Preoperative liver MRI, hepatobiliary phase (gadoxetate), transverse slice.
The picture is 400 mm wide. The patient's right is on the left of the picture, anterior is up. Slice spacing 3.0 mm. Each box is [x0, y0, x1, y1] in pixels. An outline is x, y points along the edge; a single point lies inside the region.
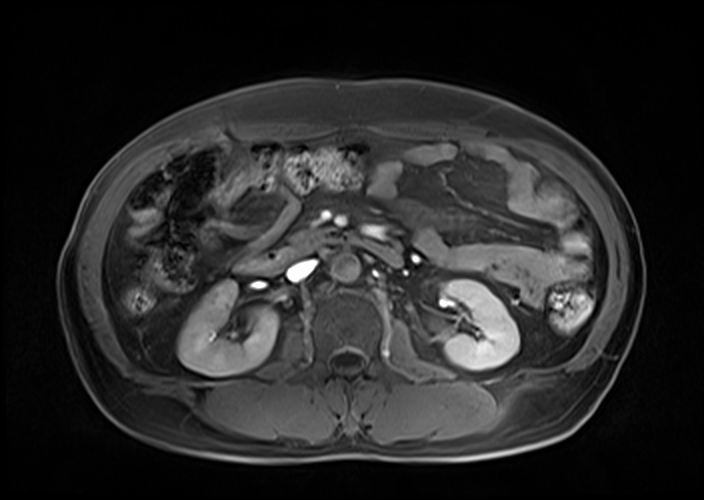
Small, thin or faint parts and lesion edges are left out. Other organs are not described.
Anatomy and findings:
- Right paraspinal musculature: [212, 382, 347, 443]
- Left paraspinal musculature: [358, 384, 497, 443]